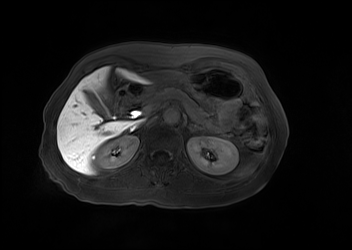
Liver MRI in the hepatobiliary phase after gadoxetic acid, axial image.
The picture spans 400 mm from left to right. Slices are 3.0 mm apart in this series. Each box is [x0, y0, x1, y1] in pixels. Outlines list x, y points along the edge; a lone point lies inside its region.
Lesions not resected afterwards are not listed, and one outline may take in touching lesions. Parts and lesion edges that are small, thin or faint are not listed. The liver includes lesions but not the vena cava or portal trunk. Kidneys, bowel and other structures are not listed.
The liver occupies outline 104,67 109,67 105,77 105,82 98,87 85,86 86,90 81,90 89,107 105,123 115,121 135,121 139,119 144,119 144,121 128,126 119,134 106,138 98,144 90,153 90,163 94,174 85,174 73,169 63,158 57,142 57,123 71,93 82,81 82,79 and outline 116,68 123,68 124,69 126,69 127,70 132,72 134,74 135,74 136,75 137,75 138,76 139,76 146,80 147,80 148,82 150,83 150,84 144,84 143,83 138,82 137,81 131,80 130,79 121,75 119,73 115,72. The right paraspinal musculature lies at (133, 178). The left paraspinal musculature lies at (185, 181).
No lesion that was later resected is cut by this slice.